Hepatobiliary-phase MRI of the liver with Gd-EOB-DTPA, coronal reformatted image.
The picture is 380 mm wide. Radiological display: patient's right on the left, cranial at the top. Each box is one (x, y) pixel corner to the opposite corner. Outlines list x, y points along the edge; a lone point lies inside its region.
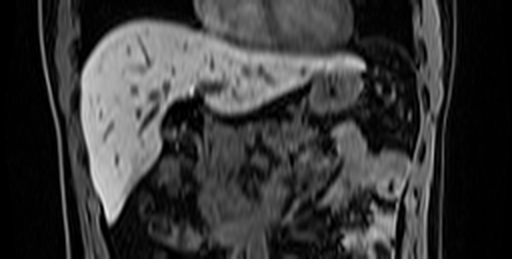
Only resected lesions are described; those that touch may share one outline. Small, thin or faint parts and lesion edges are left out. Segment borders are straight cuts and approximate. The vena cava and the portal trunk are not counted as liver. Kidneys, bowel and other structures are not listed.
The liver is seen at outline 129,20 184,24 233,49 307,57 353,53 365,71 317,72 247,112 212,108 206,94 218,93 222,86 197,84 190,96 165,106 159,122 161,148 109,222 90,172 82,74 96,45.
No resected lesion lies on this slice.